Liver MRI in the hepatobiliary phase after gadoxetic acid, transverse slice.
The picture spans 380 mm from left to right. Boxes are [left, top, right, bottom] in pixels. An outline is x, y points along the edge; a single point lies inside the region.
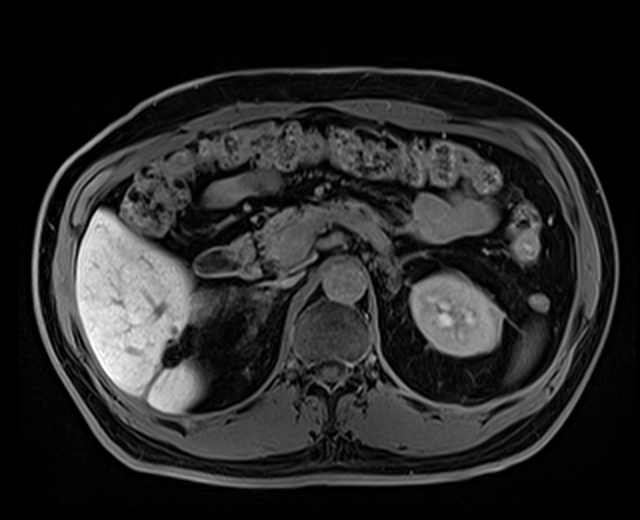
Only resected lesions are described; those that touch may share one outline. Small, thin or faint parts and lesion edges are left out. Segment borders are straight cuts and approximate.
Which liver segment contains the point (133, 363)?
Segment 6.
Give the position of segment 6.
Outline 188,318 177,337 163,348 159,360 162,370 183,364 197,376 197,395 179,411 162,411 148,401 145,393 134,395 118,387 92,349.
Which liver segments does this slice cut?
Segments 5 and 6.
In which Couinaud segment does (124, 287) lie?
Segment 5.